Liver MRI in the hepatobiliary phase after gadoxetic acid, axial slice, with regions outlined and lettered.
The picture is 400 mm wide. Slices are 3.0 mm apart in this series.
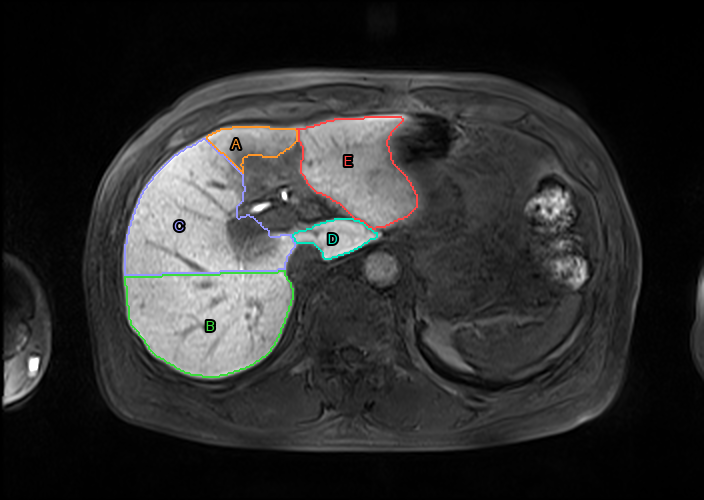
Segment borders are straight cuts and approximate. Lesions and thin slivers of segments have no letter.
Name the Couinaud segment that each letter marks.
A: segment 4
B: segment 6
C: segment 5
D: segment 1
E: segment 3